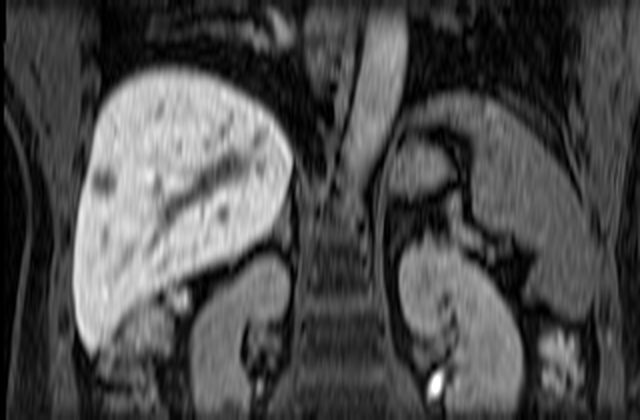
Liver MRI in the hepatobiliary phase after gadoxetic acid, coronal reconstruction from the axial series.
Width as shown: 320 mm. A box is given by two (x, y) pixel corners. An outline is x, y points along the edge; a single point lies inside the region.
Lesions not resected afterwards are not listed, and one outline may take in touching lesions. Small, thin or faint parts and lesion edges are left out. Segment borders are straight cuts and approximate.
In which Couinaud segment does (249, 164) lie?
Segment VII.
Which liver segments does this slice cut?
Segments V, VI, VII and VIII.
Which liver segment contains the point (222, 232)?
Segment VI.
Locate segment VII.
Outline (191, 70) (198, 70) (201, 77) (216, 77) (219, 84) (228, 84) (231, 91) (240, 91) (269, 113) (291, 162) (278, 209) (206, 208) (210, 155) (196, 131).
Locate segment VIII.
Outline (145, 70) (189, 71) (189, 96) (197, 120) (195, 131) (203, 152) (209, 155) (205, 208) (80, 209) (100, 113) (115, 91) (120, 91) (131, 77) (142, 77).
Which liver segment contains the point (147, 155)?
Segment VIII.
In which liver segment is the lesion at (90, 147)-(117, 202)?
Segment VIII.
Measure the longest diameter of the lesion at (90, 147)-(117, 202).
About 29 mm.